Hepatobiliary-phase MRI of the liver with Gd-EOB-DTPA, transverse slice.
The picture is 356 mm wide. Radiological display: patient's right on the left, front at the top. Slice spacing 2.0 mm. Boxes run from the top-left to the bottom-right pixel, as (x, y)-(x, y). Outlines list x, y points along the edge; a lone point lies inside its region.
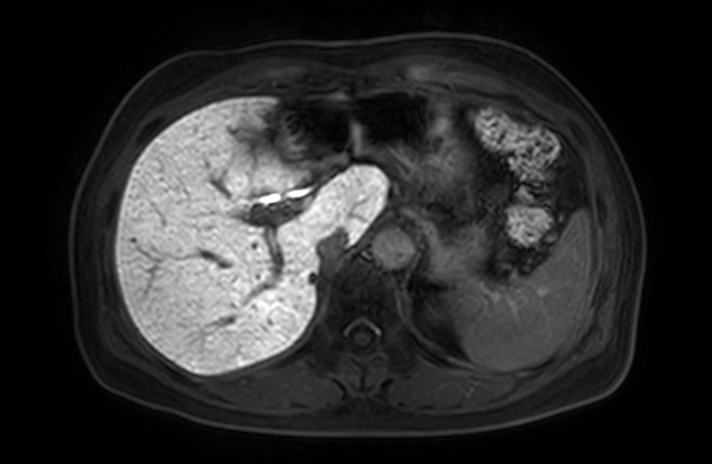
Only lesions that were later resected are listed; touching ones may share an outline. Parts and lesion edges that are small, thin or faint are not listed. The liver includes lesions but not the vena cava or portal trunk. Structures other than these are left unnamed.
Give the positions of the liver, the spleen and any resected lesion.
Liver: outline (232, 98) (269, 102) (243, 143) (293, 176) (249, 196) (243, 221) (268, 240) (354, 166) (377, 168) (387, 189) (359, 239) (338, 229) (315, 244) (313, 311) (285, 349) (198, 373) (136, 325) (120, 285) (116, 234) (142, 152) (184, 116). The spleen is seen at outline (574, 214) (585, 214) (585, 221) (589, 222) (591, 263) (581, 307) (565, 337) (537, 361) (517, 367) (496, 367) (470, 357) (464, 338) (454, 325) (452, 306) (458, 290) (501, 290) (508, 284) (523, 282) (554, 257).